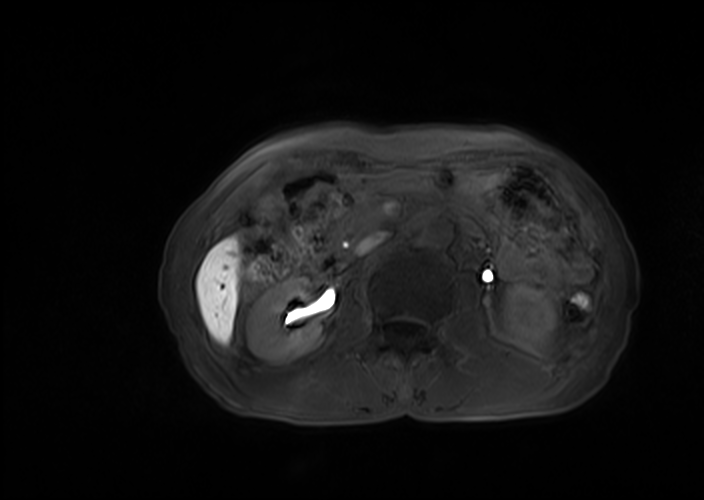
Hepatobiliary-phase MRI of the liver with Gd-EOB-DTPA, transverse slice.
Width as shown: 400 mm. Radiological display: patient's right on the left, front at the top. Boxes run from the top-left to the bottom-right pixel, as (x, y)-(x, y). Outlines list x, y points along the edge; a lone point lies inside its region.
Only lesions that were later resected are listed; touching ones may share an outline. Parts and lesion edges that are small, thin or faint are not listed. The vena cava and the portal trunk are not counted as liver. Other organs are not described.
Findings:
- Liver: (198, 236)-(239, 343)
- Right paraspinal muscle group: (350, 384)
- Left paraspinal muscle group: (459, 383)